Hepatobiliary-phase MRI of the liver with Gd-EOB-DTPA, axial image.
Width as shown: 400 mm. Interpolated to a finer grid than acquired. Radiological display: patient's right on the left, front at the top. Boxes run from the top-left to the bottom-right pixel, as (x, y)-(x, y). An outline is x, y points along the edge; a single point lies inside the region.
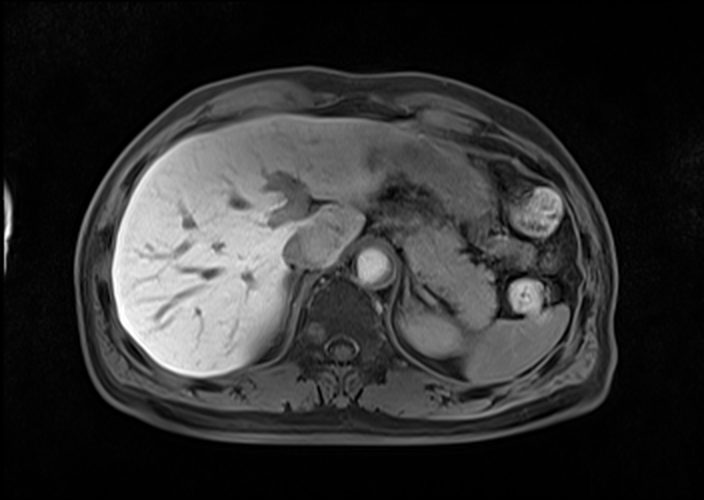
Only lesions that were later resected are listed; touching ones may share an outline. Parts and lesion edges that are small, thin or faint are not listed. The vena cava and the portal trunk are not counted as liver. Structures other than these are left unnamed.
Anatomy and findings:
- Liver: outline (284, 112) (379, 120) (409, 139) (369, 152) (367, 207) (339, 202) (355, 208) (365, 221) (335, 261) (324, 265) (306, 257) (302, 230) (291, 234) (283, 250) (289, 275) (281, 311) (257, 353) (223, 375) (174, 373) (152, 359) (118, 317) (112, 260) (132, 192) (146, 170) (178, 142)
- Spleen: outline (556, 308) (565, 310) (569, 321) (539, 359) (509, 377) (476, 379) (470, 375) (468, 356) (482, 341) (486, 330) (539, 318) (540, 314)
- Focal liver lesion: outline (324, 202) (351, 208) (363, 218) (349, 245) (335, 261) (325, 265) (306, 257) (300, 239) (302, 228); longest diameter 39 mm here